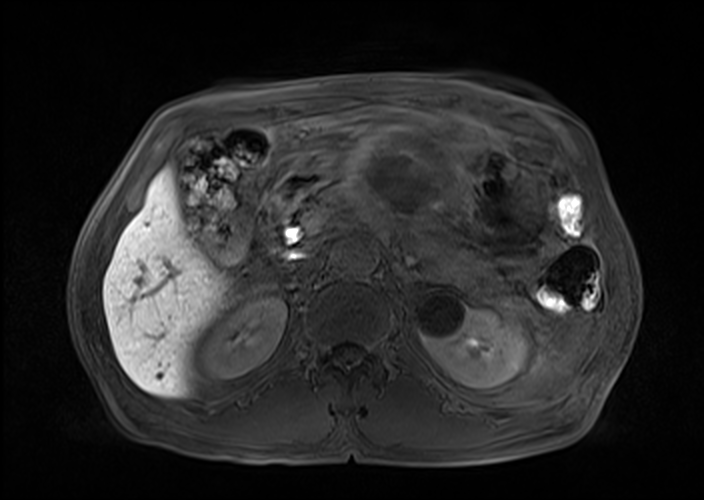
Gadoxetic acid (Gd-EOB-DTPA) enhanced liver MRI, hepatobiliary phase, axial slice.
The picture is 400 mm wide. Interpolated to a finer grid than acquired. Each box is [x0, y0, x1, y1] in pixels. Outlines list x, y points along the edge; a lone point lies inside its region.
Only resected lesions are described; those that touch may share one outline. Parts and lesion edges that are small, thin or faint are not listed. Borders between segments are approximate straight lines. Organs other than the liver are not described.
Segment III lies at (395, 168). Segment V lies at outline 160,166 177,180 187,233 211,258 223,285 104,301 102,280 112,261 118,236 144,205 148,184. Segment VI: [104, 286, 223, 397]. The focal liver lesion lies at [358, 128, 447, 217], located in segment III, measuring 55 mm on this slice.